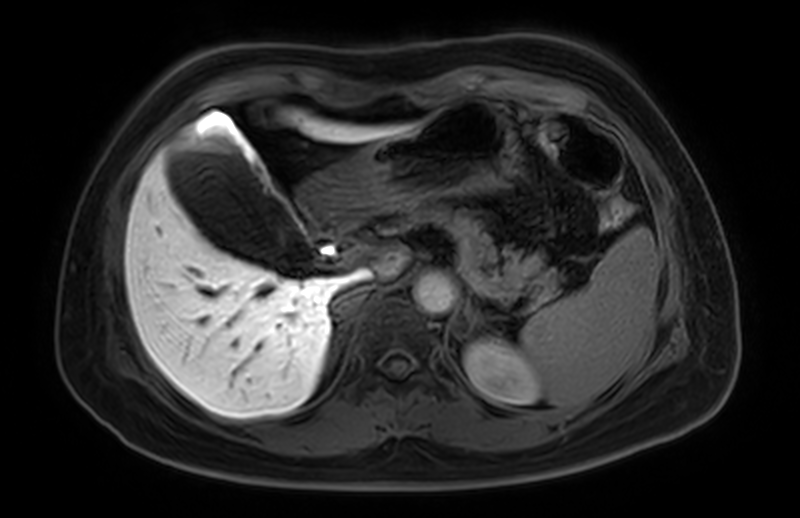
Gd-EOB-DTPA MRI, hepatobiliary phase, before liver resection, axial image.
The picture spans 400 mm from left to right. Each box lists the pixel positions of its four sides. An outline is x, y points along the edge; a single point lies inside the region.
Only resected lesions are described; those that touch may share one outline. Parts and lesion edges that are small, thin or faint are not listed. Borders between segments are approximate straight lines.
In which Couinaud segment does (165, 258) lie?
S5.
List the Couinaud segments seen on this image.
S3, S5 and S6.
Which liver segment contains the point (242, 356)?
S6.
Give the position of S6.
left=130, top=296, right=329, bottom=417.
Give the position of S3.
Outline (290, 110) (299, 110) (310, 118) (324, 122) (371, 126) (372, 128) (388, 124) (413, 124) (426, 118) (431, 121) (423, 129) (403, 137) (340, 143) (339, 141) (316, 139) (304, 133) (299, 125) (290, 121) (288, 117).